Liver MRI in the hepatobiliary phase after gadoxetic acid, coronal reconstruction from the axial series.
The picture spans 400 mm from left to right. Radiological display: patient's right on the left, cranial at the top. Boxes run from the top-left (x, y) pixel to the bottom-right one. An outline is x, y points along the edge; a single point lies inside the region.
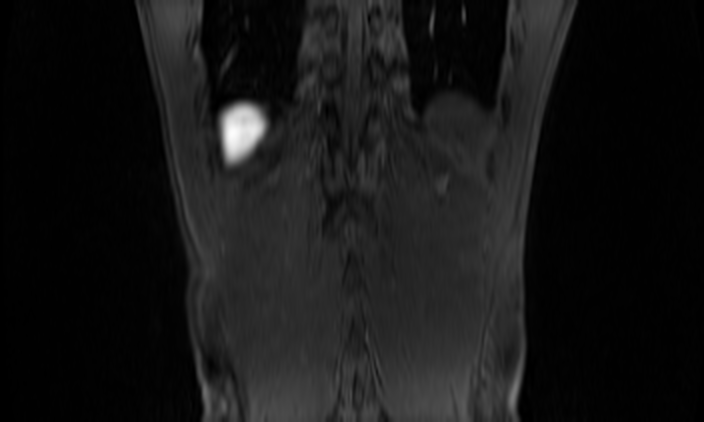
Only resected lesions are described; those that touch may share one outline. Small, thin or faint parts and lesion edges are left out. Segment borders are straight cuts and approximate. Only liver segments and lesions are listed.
{"Couinaud segment VII": "(240, 129)"}